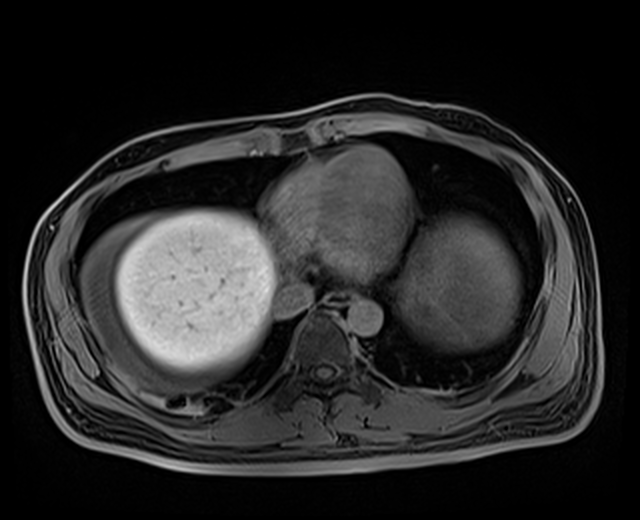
Liver MRI in the hepatobiliary phase after gadoxetic acid, transverse slice.
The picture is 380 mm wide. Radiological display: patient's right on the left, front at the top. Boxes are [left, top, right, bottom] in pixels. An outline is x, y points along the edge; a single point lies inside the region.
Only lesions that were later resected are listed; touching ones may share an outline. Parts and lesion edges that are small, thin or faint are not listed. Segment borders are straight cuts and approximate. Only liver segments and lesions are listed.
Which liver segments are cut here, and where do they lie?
Couinaud segment IV lies at outline 190,212 231,214 249,224 267,250 273,274 271,289 264,289 156,225. Couinaud segment VII is seen at outline 250,322 261,322 261,331 239,355 229,361 193,369 174,367 160,361 134,335 138,332. Couinaud segment VIII occupies outline 154,226 163,228 250,282 269,290 269,305 263,319 134,333 120,307 118,270 132,244.